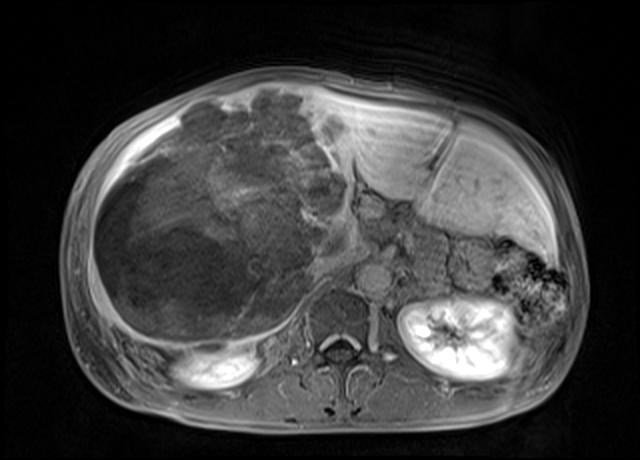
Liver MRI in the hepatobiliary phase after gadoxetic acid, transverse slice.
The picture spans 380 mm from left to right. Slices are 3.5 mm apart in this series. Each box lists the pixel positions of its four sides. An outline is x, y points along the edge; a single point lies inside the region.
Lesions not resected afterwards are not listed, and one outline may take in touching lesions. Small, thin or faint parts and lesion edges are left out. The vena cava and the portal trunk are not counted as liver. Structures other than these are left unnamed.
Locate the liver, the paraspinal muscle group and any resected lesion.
The liver is seen at left=86, top=82, right=561, bottom=353. The right paraspinal muscle group lies at (280, 399). Left paraspinal muscle group: (401, 397). Liver lesion: left=92, top=88, right=377, bottom=353, longest diameter 178 mm here, darker than the surrounding parenchyma.